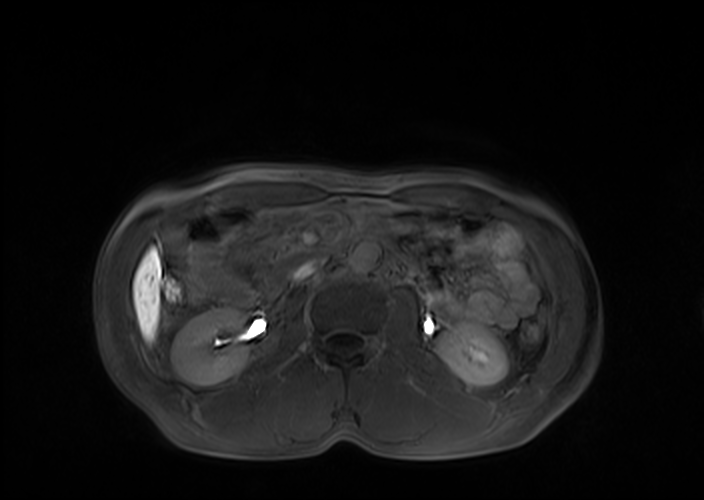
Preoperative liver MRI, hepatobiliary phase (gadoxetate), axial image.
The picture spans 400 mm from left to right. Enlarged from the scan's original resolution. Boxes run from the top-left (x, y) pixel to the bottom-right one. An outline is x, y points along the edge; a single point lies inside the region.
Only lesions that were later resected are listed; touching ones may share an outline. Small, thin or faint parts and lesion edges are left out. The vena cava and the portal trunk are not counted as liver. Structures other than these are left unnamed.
{"liver": "outline 148,248 157,250 159,267 161,268 159,289 157,290 159,292 157,329 153,339 146,339 142,335 136,308 134,307 134,276", "right paraspinal muscle group (erector spinae)": "outline 280,368 311,368 316,374 329,372 337,376 337,407 331,412 331,427 321,437 238,441 204,421 202,404 208,392 226,386 255,384", "left paraspinal muscle group (erector spinae)": "outline 382,360 402,374 415,376 416,380 485,400 487,419 483,429 475,437 463,441 422,441 417,437 384,439 370,433 362,427 354,409 352,386 356,376 379,374"}